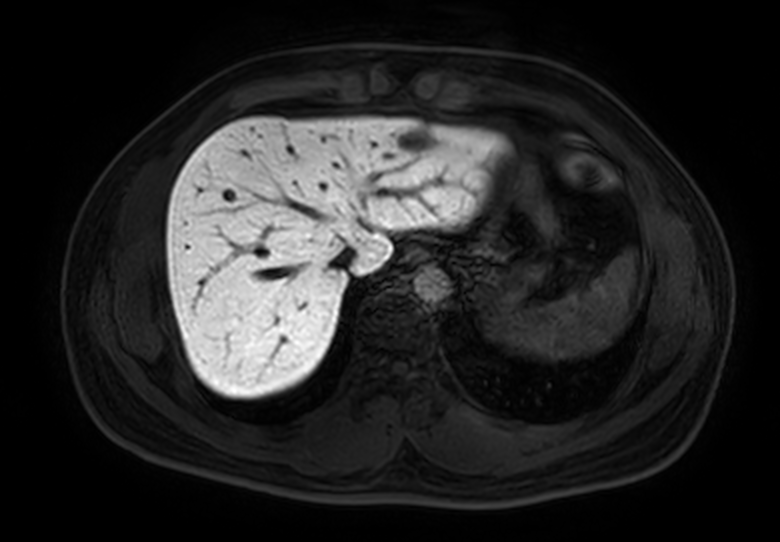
Hepatobiliary-phase MRI of the liver with Gd-EOB-DTPA, axial image.
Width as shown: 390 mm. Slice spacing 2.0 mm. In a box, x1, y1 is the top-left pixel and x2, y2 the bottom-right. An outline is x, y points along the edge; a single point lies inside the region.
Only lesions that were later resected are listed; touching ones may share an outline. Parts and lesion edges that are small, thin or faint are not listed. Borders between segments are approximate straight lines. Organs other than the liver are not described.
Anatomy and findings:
- Segment I: x1=346 y1=232 x2=391 y2=275
- Segment II: x1=320 y1=116 x2=513 y2=241
- Segment IV: outline 260,118 319,118 325,223 206,141 234,122
- Segment VII: outline 334,258 337,259 329,271 345,272 349,283 337,308 329,343 309,367 275,387 251,395 222,393 194,373 182,353 168,290
- Segment VIII: outline 202,142 217,148 349,240 341,246 341,257 168,289 168,194 182,162
- Focal liver lesion: x1=398 y1=128 x2=435 y2=151; in segment II; longest diameter 19 mm here; hypointense relative to the liver